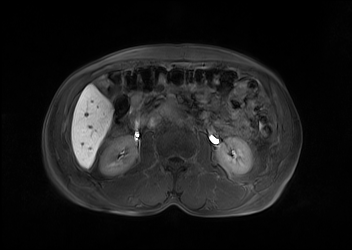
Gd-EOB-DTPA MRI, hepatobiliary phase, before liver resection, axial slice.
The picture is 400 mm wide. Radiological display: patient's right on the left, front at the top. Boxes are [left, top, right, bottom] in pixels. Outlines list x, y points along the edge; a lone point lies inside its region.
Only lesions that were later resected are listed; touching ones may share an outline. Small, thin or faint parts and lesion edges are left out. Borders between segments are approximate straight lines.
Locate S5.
Outline 91,84 93,84 104,96 109,99 112,105 113,114 110,127 108,129 82,128 81,130 72,130 72,119 78,100 83,90.
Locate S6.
Outline 82,129 107,130 99,142 89,167 84,167 79,164 72,146 71,131 81,131.
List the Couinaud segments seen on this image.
S5 and S6.
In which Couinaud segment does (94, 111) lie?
S5.